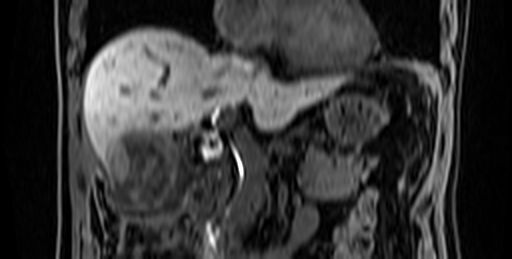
Gd-EOB-DTPA MRI, hepatobiliary phase, before liver resection, coronal reformatted image.
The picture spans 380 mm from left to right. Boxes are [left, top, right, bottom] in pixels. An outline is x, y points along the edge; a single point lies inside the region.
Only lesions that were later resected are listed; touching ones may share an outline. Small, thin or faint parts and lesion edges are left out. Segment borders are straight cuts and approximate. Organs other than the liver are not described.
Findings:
- S2: outline 239,60 247,65 267,65 271,74 269,79 279,85 294,85 309,73 348,73 349,79 309,108 250,108 248,104 230,104 236,91 236,61
- S3: outline 250,109 294,109 295,116 285,122 287,128 279,128 276,133 265,133 262,128 256,128 256,122 252,120 256,114 250,112
- S4: outline 214,57 239,57 235,61 235,91 229,104 215,106 216,109 224,109 225,112 202,112 204,106 200,102 204,94 200,86 206,85 214,75
- S5: outline 85,117 199,118 195,128 153,130 171,134 201,179 187,187 183,205 173,211 176,218 114,213 102,193 108,183 100,175 106,171 88,144
- S8: outline 139,24 178,28 213,57 213,75 199,86 203,108 197,116 82,116 90,71 86,65 92,63 92,53 109,36 119,36
- Lesion: outline 125,125 146,125 161,134 177,154 183,154 173,179 183,199 173,211 176,218 121,218 106,201 102,187 108,183 100,176 106,172 106,146 116,144; lying in S5; 79 mm across on this slice; hypointense relative to the liver